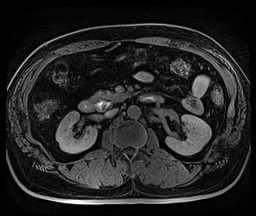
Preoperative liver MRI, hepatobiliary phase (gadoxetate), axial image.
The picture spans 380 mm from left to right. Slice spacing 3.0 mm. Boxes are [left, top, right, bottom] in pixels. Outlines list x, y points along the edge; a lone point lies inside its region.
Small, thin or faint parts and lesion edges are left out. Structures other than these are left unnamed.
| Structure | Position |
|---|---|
| right paraspinal musculature | [71, 159, 126, 188] |
| left paraspinal musculature | [134, 159, 188, 187] |